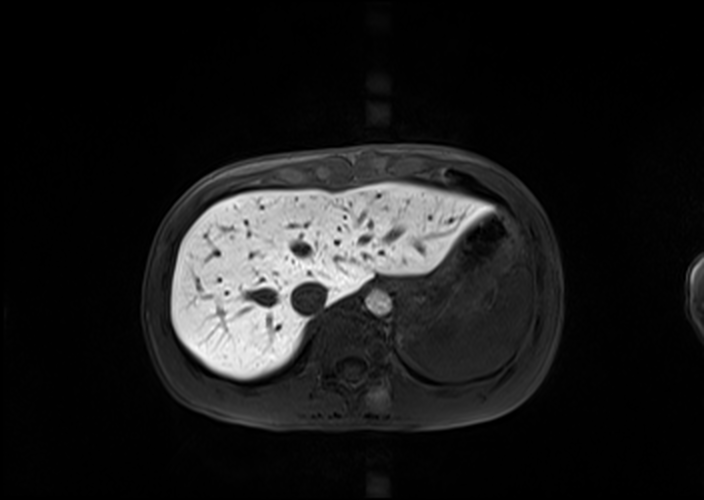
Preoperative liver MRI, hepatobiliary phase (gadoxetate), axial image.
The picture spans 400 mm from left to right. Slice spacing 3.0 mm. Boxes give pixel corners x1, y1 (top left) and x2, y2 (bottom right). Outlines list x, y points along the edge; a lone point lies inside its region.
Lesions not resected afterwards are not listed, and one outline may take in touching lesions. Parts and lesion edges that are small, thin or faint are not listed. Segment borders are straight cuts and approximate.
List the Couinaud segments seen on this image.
Couinaud segments I, II, IV, VII and VIII.
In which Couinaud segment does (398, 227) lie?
Couinaud segment II.
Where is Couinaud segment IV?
Outline 278,190 351,190 349,261 338,261 327,271 318,273.
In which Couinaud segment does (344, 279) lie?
Couinaud segment I.
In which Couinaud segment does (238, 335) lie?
Couinaud segment VII.